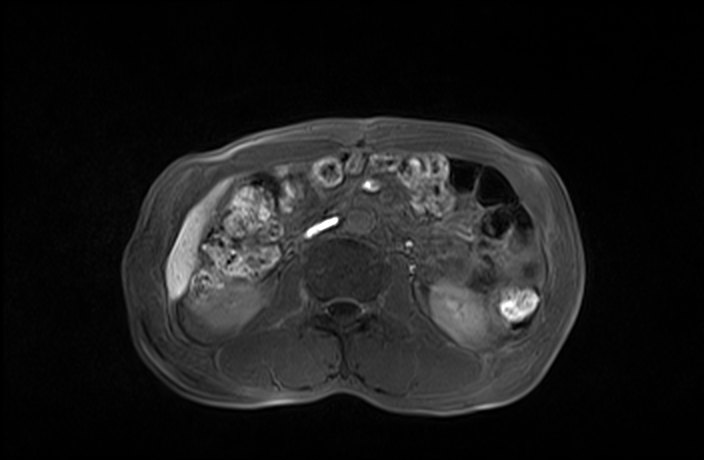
Gadoxetic acid (Gd-EOB-DTPA) enhanced liver MRI, hepatobiliary phase, axial slice.
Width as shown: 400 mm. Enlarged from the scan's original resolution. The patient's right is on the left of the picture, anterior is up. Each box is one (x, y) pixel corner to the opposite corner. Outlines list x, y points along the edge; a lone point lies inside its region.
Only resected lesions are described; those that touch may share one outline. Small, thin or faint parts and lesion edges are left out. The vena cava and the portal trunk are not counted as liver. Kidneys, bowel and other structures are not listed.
{"liver": "outline 226,178 231,178 233,181 229,184 227,191 217,200 217,203 207,212 207,217 199,234 195,263 187,282 187,289 177,298 177,301 170,301 166,289 166,262 168,261 170,248 188,214 196,206 200,205 200,202 210,190 213,190", "right paraspinal musculature": "(216, 330) to (337, 389)", "left paraspinal musculature": "(350, 334) to (479, 395)"}